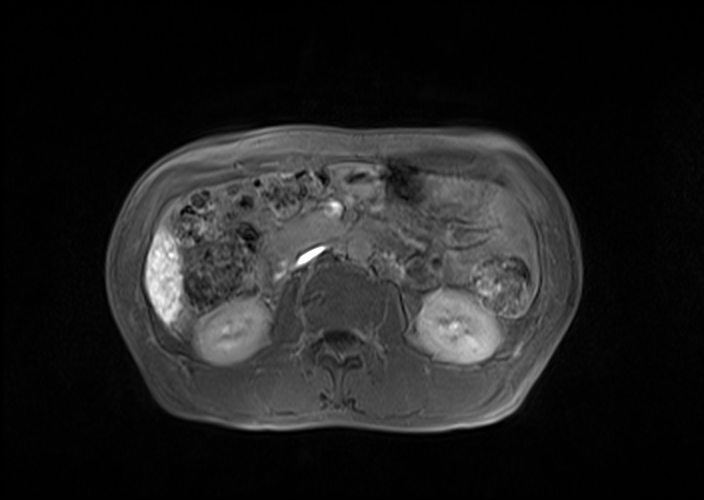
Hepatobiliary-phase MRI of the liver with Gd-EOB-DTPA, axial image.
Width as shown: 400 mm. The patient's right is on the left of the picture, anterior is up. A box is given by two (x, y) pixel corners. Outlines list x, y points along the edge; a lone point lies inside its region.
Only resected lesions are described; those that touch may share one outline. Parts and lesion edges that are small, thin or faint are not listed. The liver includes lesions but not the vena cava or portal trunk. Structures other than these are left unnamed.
The liver is seen at (146, 228)-(181, 323). The right paraspinal musculature lies at (289, 387). The left paraspinal musculature lies at (401, 385).
No resected lesion lies on this slice.